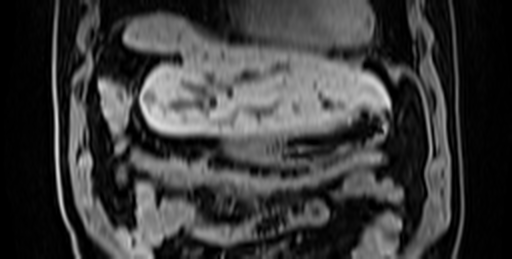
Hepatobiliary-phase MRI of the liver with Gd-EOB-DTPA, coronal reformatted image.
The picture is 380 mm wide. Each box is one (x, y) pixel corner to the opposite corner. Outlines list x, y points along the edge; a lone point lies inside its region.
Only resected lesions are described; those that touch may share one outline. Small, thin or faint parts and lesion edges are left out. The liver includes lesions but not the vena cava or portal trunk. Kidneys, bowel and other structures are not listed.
The liver is seen at (124, 12) to (393, 137). Lesion: (144, 89) to (155, 104), longest diameter 13 mm here.